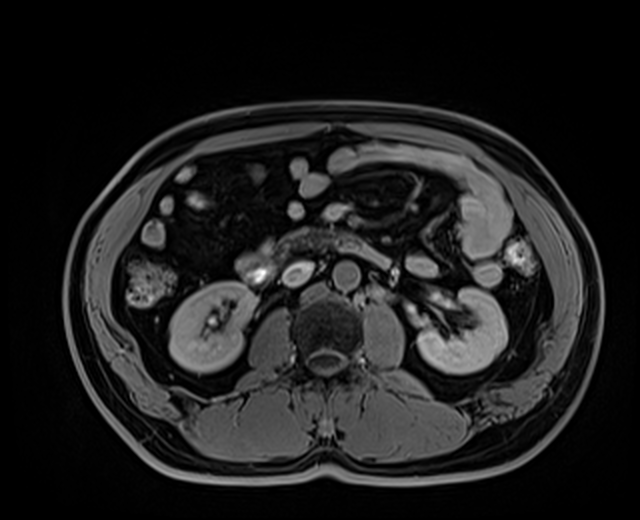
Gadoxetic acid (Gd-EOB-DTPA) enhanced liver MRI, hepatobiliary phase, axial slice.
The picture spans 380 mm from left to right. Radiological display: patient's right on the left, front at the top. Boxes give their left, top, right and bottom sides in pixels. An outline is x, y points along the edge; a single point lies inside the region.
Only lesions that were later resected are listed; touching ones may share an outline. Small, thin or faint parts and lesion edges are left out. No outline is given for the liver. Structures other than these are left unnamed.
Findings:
- Right paraspinal muscle group (erector spinae): outline (266, 388) (279, 388) (290, 396) (299, 392) (302, 398) (309, 392) (319, 398) (319, 415) (311, 418) (311, 429) (305, 432) (311, 441) (303, 451) (238, 457) (204, 445) (196, 433) (200, 412) (240, 398) (247, 402) (254, 392)
- Left paraspinal muscle group (erector spinae): outline (340, 390) (350, 394) (365, 394) (372, 390) (389, 392) (396, 398) (441, 404) (465, 422) (465, 431) (449, 447) (425, 455) (356, 455) (344, 445) (346, 434) (332, 411) (334, 394)